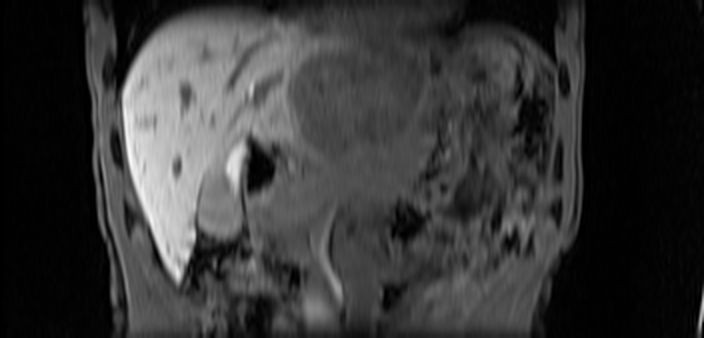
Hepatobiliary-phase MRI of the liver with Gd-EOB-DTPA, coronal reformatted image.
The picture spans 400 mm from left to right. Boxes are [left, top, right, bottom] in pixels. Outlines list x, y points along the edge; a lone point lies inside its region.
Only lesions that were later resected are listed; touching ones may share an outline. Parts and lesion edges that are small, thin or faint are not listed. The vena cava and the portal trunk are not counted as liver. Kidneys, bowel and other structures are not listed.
{"liver": "outline 207,5 261,11 305,32 400,32 429,54 421,61 433,98 419,125 397,138 398,147 371,147 354,163 295,147 283,132 268,147 252,131 232,142 201,175 195,246 174,289 134,194 122,96 136,54 158,27", "hepatic lesion": "[288, 37, 433, 163]; 83 mm across on this slice; hypointense relative to the liver"}